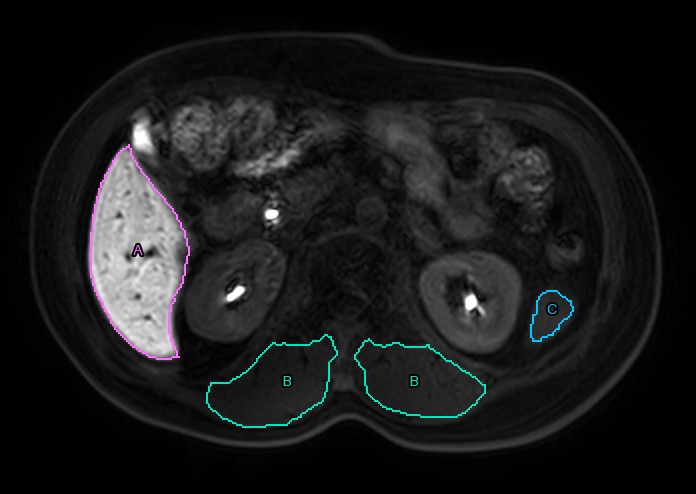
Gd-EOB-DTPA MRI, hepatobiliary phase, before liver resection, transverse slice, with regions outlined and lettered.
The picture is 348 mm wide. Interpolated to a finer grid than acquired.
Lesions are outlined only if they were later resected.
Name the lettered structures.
A: liver
B: back muscle group (paraspinal)
C: spleen